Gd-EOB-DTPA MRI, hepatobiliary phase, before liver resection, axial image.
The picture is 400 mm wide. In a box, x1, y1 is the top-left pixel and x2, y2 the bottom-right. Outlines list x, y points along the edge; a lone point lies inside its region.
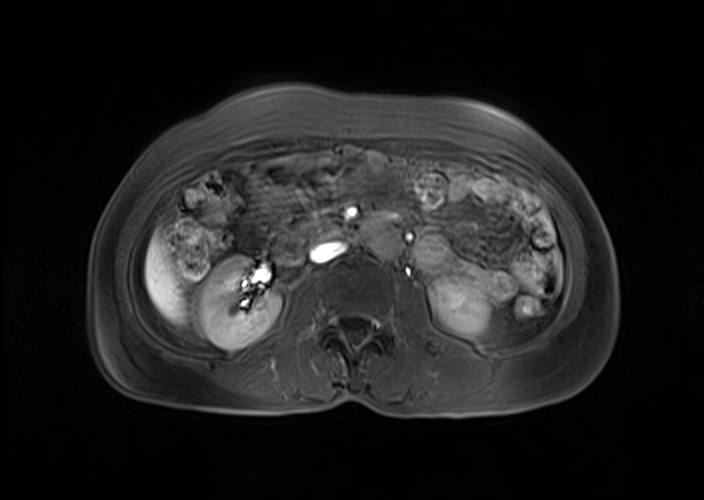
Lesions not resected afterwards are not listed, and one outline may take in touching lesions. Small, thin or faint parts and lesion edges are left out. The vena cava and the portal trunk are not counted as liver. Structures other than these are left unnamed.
The liver is seen at x1=146 y1=238 x2=185 y2=321. The right back muscle group (paraspinal) lies at (305, 370). The left back muscle group (paraspinal) lies at (409, 372).